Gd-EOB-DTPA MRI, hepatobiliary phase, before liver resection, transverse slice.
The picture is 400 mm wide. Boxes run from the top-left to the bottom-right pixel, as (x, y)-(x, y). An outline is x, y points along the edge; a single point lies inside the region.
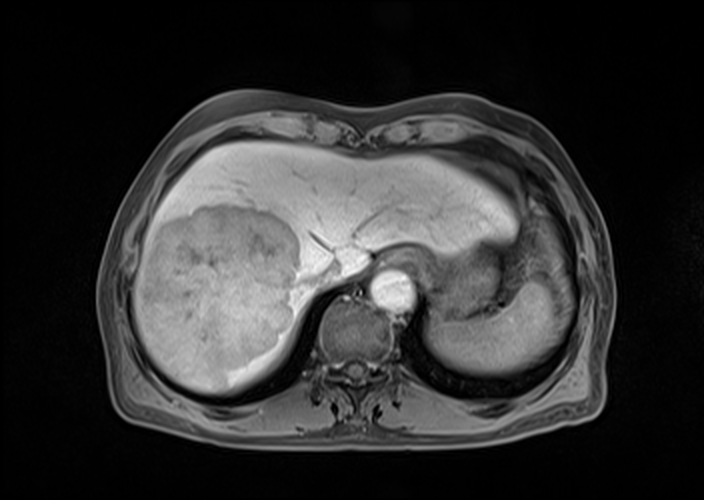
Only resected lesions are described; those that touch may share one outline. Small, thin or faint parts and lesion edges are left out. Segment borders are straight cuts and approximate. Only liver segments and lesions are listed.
Couinaud segment I: outline (344, 246) (357, 246) (365, 250) (369, 256) (367, 265) (361, 271) (347, 277) (342, 275) (340, 264) (334, 257) (334, 252). Couinaud segment II occupies outline (396, 156) (427, 156) (485, 184) (513, 212) (517, 233) (511, 237) (482, 237) (455, 253) (440, 253) (417, 241) (398, 241) (371, 251) (354, 245) (374, 160). Couinaud segment IV is seen at outline (238, 142) (291, 144) (325, 150) (352, 160) (373, 160) (353, 245) (344, 245) (335, 251) (326, 247) (216, 151) (216, 148). Couinaud segment VII is seen at outline (306, 282) (311, 282) (313, 291) (299, 310) (279, 355) (265, 371) (227, 391) (194, 393) (176, 383) (154, 361) (138, 333) (140, 326) (152, 322). Couinaud segment VIII occupies outline (212, 150) (329, 248) (333, 257) (319, 273) (311, 276) (311, 281) (136, 327) (134, 294) (156, 214) (180, 178). The liver lesion lies at outline (224, 202) (273, 212) (297, 234) (299, 267) (293, 283) (287, 286) (295, 323) (269, 353) (240, 371) (227, 391) (194, 393) (176, 383) (150, 355) (136, 327) (134, 294) (146, 244) (158, 224) (189, 216) (200, 204), lying in Couinaud segment VIII, partly also Couinaud segment VII, 112 mm across on this slice.